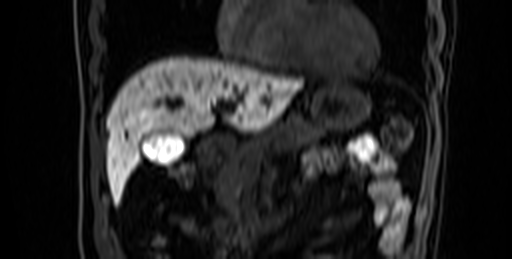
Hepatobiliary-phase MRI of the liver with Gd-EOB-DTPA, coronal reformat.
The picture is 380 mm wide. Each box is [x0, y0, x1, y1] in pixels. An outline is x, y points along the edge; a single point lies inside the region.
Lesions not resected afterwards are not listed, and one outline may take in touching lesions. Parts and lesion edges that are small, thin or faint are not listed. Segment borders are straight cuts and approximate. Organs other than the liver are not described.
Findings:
- Segment II (left lateral section, superior): [230, 65, 301, 105]
- Segment III (left lateral section, inferior): [230, 105, 283, 128]
- Segment IV (left medial section): [172, 57, 231, 133]
- Segment V (right anterior section, inferior): outline 108,121 173,122 172,133 165,133 162,128 159,128 156,133 143,134 139,142 139,160 125,179 119,201 114,201 108,180 106,164 108,138 110,136
- Segment VIII (right anterior section, superior): [108, 57, 179, 120]
- Liver lesion: [166, 93, 185, 112]; lying in segment IV with extension into segment VIII; longest diameter 18 mm here; darker than the surrounding parenchyma